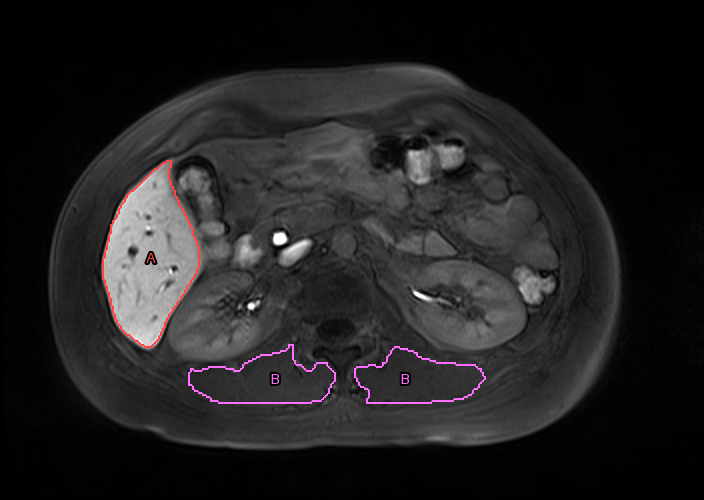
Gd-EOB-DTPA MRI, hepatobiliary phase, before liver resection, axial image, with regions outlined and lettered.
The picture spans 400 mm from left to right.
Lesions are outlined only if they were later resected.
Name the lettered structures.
A: liver
B: paraspinal muscle group (erector spinae)